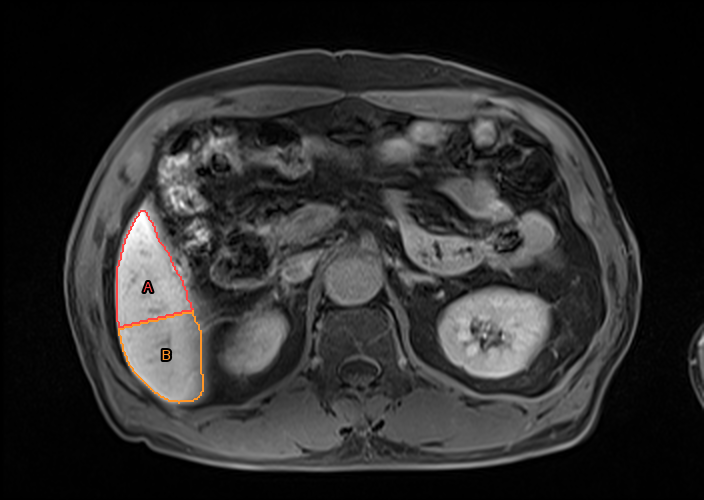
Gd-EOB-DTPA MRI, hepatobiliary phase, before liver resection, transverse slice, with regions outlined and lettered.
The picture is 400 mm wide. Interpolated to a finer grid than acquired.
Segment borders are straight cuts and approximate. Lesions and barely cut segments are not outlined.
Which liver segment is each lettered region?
A: S5
B: S6